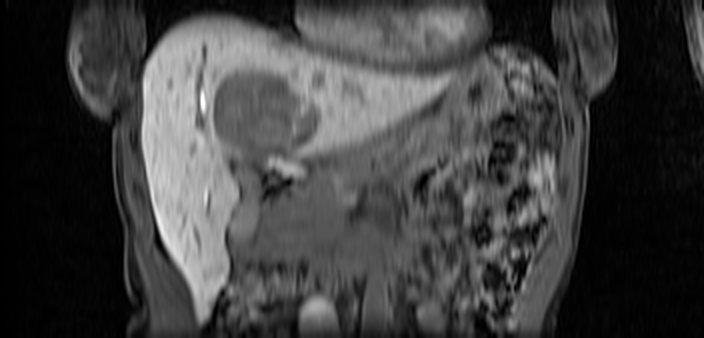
Preoperative liver MRI, hepatobiliary phase (gadoxetate), coronal reformatted image.
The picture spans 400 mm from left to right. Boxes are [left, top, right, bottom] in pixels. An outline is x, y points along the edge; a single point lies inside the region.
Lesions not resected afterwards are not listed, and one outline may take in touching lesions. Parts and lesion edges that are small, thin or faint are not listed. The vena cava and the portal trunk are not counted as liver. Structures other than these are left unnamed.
The liver occupies outline 199,16 258,26 273,48 317,48 319,63 364,63 367,74 449,75 446,89 393,120 382,136 303,152 300,163 265,163 257,152 250,163 229,165 239,191 223,233 229,267 204,321 196,320 188,281 162,241 140,141 150,54 165,32. The focal liver lesion is seen at outline 225,74 286,74 291,88 303,91 303,104 297,107 293,122 297,135 292,147 286,152 228,151 228,138 216,135 212,120 214,96 218,85 224,83, longest diameter 56 mm here, darker than the surrounding parenchyma.